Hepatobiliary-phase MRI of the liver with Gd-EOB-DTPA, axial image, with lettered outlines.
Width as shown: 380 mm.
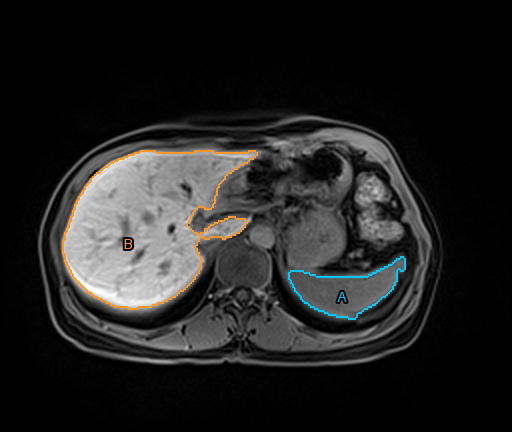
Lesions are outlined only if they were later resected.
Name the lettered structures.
A: spleen
B: liver